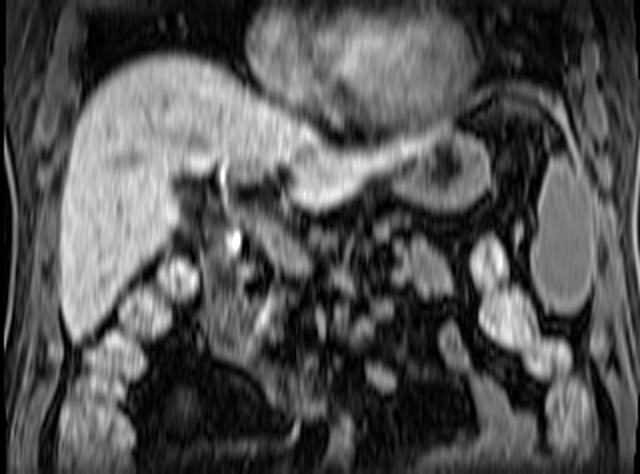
Preoperative liver MRI, hepatobiliary phase (gadoxetate), coronal reformat.
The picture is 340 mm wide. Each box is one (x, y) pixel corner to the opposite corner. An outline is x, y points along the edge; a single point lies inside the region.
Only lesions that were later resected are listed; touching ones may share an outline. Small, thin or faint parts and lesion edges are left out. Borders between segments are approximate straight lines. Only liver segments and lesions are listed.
Segment II (left lateral section, superior): (302, 151). Segment III (left lateral section, inferior) is seen at (311, 190). Segment IV (left medial section): (243, 138). Segment V (right anterior section, inferior): (109, 225). Segment VIII (right anterior section, superior) lies at (149, 121).